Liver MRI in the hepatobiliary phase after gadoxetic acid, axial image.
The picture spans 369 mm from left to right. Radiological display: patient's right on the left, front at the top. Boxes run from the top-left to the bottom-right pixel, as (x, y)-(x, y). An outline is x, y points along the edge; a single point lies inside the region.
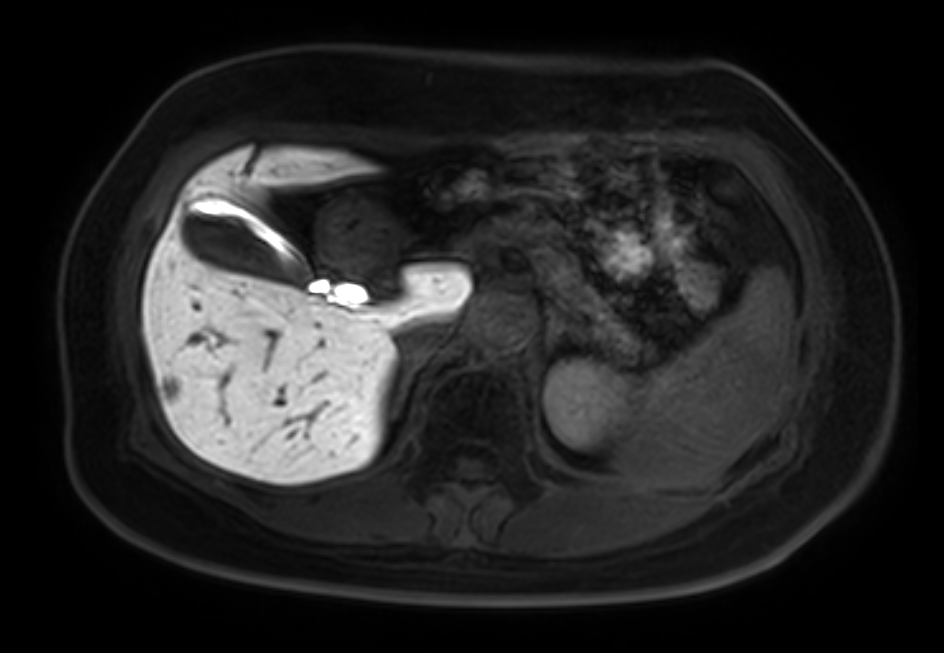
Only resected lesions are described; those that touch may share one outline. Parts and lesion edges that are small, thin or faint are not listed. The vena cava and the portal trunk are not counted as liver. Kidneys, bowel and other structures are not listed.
Located structures:
- Liver: outline (249, 146) (255, 148) (235, 193) (196, 191) (179, 209) (181, 242) (191, 260) (349, 308) (378, 308) (402, 298) (403, 263) (451, 261) (469, 274) (469, 296) (457, 310) (406, 322) (389, 334) (396, 365) (383, 389) (380, 434) (370, 454) (349, 468) (300, 479) (231, 468) (192, 449) (164, 406) (144, 317) (150, 263) (180, 193) (207, 168) and outline (282, 148) (339, 152) (362, 162) (366, 169) (316, 183) (264, 185) (254, 182) (252, 173) (258, 159) (266, 152)
- Spleen: outline (771, 269) (779, 272) (787, 290) (787, 340) (780, 379) (756, 425) (731, 452) (690, 478) (648, 483) (620, 472) (615, 465) (617, 453) (648, 413) (656, 379) (686, 360) (710, 333) (717, 333) (722, 321) (737, 312) (753, 279)
- Right paraspinal muscle group (erector spinae): outline (389, 472) (410, 497) (448, 492) (461, 509) (457, 529) (445, 536) (374, 538) (325, 536) (268, 522) (266, 511) (275, 504) (297, 504)
- Left paraspinal muscle group (erector spinae): (563, 519)